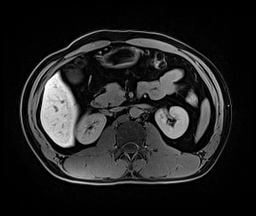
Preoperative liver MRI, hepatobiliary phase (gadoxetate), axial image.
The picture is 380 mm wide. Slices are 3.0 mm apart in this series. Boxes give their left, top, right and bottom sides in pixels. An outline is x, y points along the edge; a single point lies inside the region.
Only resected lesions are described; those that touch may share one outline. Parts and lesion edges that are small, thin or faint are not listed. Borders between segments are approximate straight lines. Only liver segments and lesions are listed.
{"Couinaud segment V": "(56, 96)", "Couinaud segment VI": "(58, 123)"}